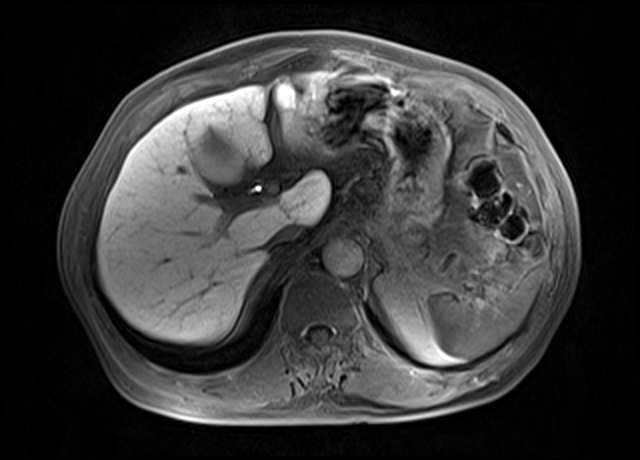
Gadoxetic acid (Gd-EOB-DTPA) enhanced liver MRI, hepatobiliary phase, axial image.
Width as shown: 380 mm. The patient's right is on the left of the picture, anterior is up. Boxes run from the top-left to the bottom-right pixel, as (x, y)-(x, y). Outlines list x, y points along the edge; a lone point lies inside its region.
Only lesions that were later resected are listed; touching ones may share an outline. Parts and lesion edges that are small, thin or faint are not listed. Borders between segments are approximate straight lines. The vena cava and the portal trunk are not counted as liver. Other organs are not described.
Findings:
- Liver: outline (246, 86) (261, 88) (265, 96) (261, 121) (269, 157) (263, 163) (242, 159) (213, 131) (191, 148) (193, 167) (223, 223) (273, 206) (312, 172) (329, 180) (329, 201) (315, 223) (288, 223) (259, 246) (265, 257) (227, 331) (191, 341) (152, 335) (124, 317) (102, 281) (98, 246) (108, 196) (130, 150) (154, 126) (192, 102) and outline (314, 72) (335, 74) (327, 84) (327, 115) (315, 131) (305, 136) (299, 147) (290, 147) (284, 131) (282, 108) (276, 99) (276, 88) (288, 78) (309, 78)
- Spleen: outline (538, 264) (549, 266) (539, 295) (521, 323) (503, 341) (473, 357) (458, 357) (444, 345) (436, 316) (430, 309) (430, 300) (434, 296) (451, 296) (464, 308) (493, 308) (503, 304)
- Hepatic lesion: outline (288, 78) (313, 78) (325, 88) (323, 99) (309, 115) (286, 111) (278, 103) (276, 88); located in segment III; 30 mm across on this slice